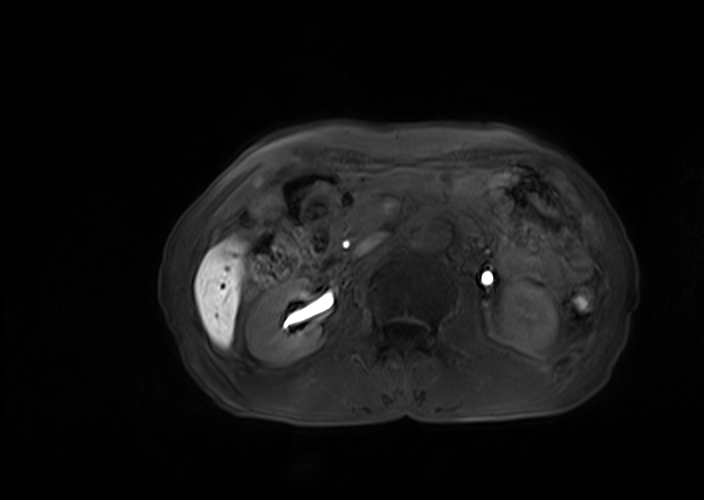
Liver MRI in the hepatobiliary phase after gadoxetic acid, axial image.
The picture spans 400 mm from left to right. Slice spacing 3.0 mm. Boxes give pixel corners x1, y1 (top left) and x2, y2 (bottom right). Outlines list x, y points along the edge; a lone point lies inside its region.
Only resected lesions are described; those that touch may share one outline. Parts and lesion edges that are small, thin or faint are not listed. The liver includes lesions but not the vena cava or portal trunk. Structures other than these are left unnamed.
Liver: outline 236,230 247,230 251,241 243,262 231,339 220,345 200,315 198,276 208,252. The right paraspinal muscle group (erector spinae) lies at (321, 387). The left paraspinal muscle group (erector spinae) is seen at (455, 383).
This slice passes through no resected lesion.